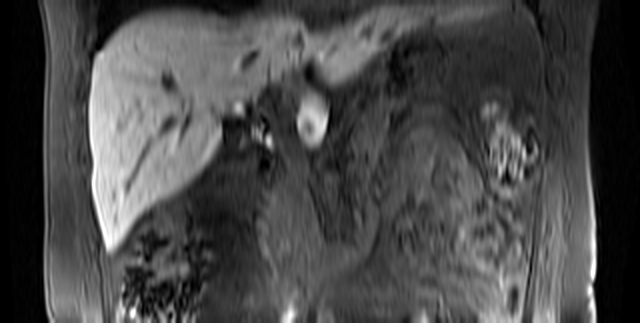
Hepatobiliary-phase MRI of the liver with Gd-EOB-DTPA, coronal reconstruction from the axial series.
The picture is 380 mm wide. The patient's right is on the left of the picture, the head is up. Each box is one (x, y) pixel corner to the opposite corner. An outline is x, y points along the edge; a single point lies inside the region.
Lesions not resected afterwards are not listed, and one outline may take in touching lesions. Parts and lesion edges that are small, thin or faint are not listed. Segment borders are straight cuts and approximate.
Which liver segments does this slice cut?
Segments I, II, III, IV, V and VIII.
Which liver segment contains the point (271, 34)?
Segment IV.
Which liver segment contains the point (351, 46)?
Segment II.